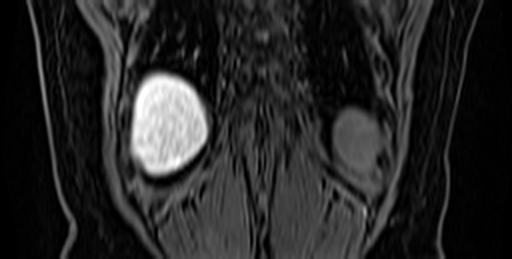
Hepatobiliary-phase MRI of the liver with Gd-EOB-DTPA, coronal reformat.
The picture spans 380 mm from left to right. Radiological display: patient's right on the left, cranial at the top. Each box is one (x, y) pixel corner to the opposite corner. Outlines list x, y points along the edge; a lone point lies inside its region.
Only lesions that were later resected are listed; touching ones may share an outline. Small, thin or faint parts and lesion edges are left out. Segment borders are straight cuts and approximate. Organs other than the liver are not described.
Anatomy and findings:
- Segment VI (right posterior section, inferior): (132, 89) to (207, 173)
- Segment VII (right posterior section, superior): (142, 74) to (189, 88)
No resected lesion lies on this slice.